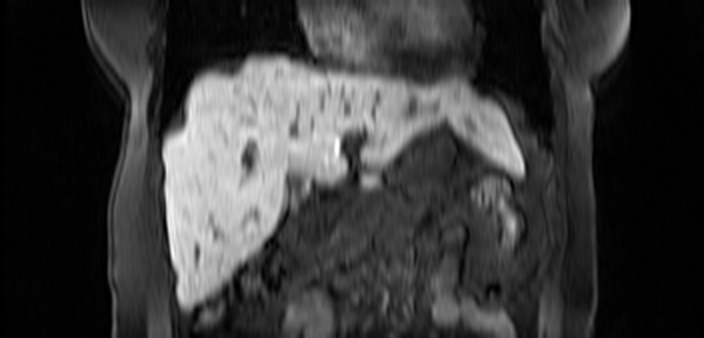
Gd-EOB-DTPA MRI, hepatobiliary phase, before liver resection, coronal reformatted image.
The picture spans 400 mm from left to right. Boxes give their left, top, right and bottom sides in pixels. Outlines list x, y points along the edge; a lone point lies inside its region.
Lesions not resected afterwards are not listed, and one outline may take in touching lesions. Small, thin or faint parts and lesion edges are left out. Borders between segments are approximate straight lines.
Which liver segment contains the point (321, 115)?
Segment IV (left medial section).
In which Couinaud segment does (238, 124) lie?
Segment VIII (right anterior section, superior).
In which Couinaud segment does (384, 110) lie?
Segment II (left lateral section, superior).
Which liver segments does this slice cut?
Segments II, III, IV, V and VIII.